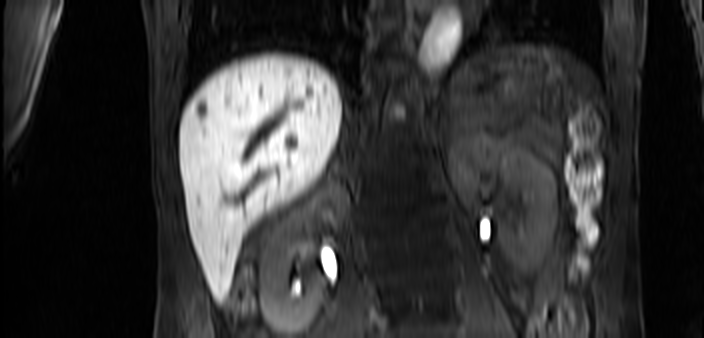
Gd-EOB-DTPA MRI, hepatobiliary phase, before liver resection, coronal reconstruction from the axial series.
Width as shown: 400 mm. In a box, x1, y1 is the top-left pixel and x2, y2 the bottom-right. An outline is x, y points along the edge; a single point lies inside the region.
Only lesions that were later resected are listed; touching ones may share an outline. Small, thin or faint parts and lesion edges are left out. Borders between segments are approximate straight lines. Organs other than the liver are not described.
Segment V (right anterior section, inferior) occupies outline 181,126 261,127 261,210 245,228 222,300 214,299 190,230 180,167. Segment VI (right posterior section, inferior) lies at outline 262,127 337,127 335,141 321,172 292,200 283,200 272,210 262,210. Segment VII (right posterior section, superior) occupies outline 264,53 296,53 299,58 318,63 337,85 341,107 339,125 262,126. Segment VIII (right anterior section, superior): outline 253,53 263,53 261,126 183,126 184,112 202,85 206,85 213,74 226,69 229,63 238,63.
This slice passes through no resected lesion.